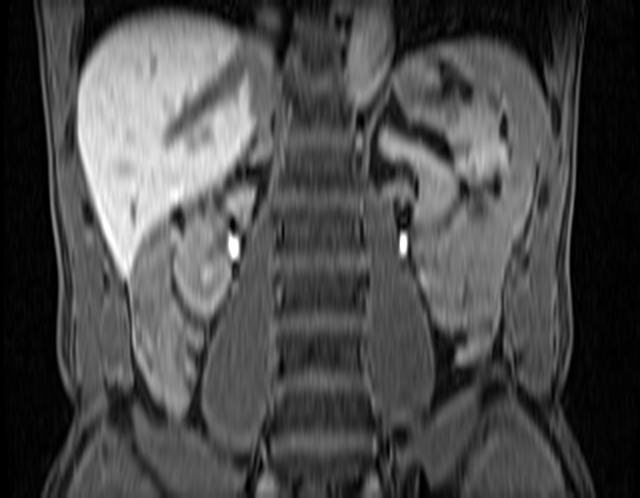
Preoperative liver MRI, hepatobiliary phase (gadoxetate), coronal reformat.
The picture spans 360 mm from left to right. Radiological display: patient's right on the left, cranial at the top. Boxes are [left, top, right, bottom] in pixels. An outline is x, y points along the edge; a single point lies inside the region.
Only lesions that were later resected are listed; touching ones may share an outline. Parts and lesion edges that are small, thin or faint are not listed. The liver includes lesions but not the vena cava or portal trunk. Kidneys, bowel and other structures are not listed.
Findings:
- Liver: outline 141,12 204,12 207,19 239,32 233,54 241,63 241,79 249,76 253,135 247,154 237,157 224,180 212,192 185,198 166,223 153,223 137,250 137,266 119,273 88,197 72,101 100,38
- Spleen: outline 395,75 404,75 405,79 411,82 411,85 405,88 409,100 420,100 423,106 443,107 445,116 440,123 431,123 428,117 417,117 410,105 402,104 392,85 and outline 439,44 504,44 530,68 541,94 543,110 547,113 545,135 530,173 515,173 510,166 514,144 508,135 502,94 483,92 480,86 475,86 469,68 457,67 448,55 442,54
No resected lesion lies on this slice.